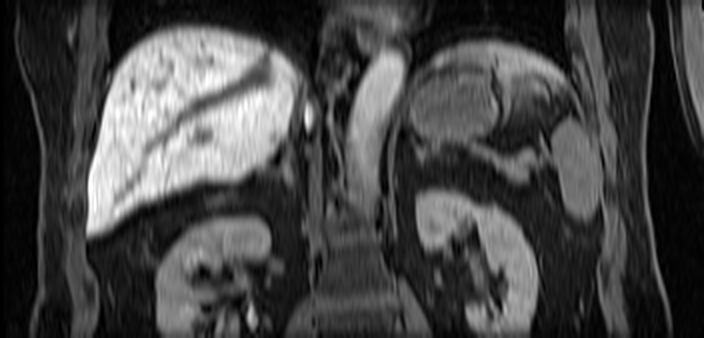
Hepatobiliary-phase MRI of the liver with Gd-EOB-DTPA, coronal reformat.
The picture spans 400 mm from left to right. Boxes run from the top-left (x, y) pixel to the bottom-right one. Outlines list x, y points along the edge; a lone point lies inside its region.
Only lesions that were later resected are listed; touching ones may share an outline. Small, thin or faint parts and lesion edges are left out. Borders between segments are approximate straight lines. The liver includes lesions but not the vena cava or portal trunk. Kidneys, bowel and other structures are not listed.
Liver: outline 175,21 230,26 233,32 248,32 283,58 290,58 299,88 289,130 265,167 251,168 246,179 238,179 236,184 193,184 177,194 161,194 158,200 137,205 116,226 109,226 104,237 87,237 88,170 112,75 128,48. The spleen occupies outline 561,127 577,128 597,170 593,204 584,216 575,216 562,199 558,159 554,157 554,138.